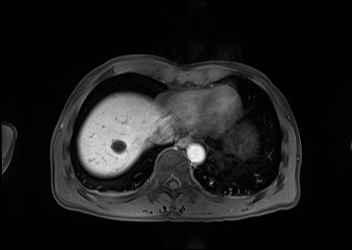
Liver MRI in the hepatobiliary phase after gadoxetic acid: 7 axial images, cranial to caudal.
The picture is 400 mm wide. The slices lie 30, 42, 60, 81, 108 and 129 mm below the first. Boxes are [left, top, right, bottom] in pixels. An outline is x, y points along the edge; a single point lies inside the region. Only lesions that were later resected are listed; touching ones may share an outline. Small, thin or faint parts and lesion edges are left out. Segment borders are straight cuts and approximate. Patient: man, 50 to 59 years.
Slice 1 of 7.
Shows segments 4, 7 and 8.
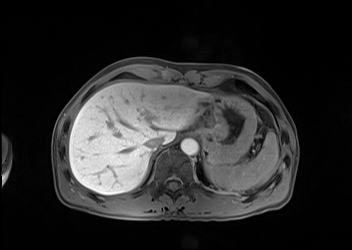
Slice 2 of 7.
Shows segments 1, 2, 4, 7 and 8.
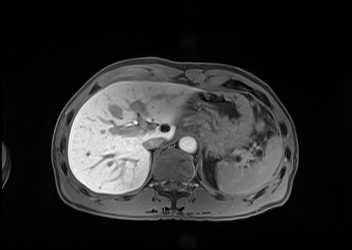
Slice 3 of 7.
Shows segments 1, 3, 4, 5 and 6.
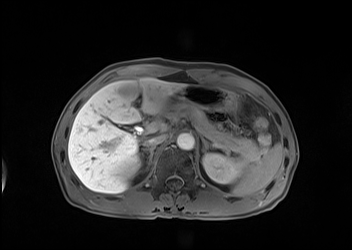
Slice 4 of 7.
Shows segments 3, 4, 5 and 6. Liver lesion at [118, 84, 136, 99], located in segment 4, measuring 22 mm on this slice, darker than the surrounding parenchyma.
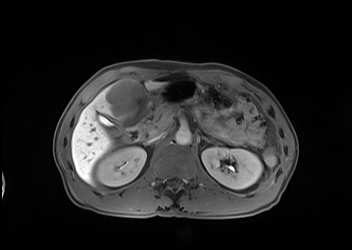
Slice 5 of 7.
Shows segments 3, 4, 5 and 6. Liver lesion at [105, 78, 145, 118], located in segment 4, 49 mm across on this slice, hypointense to the surrounding liver.
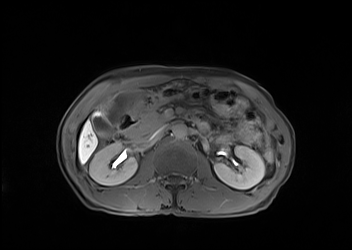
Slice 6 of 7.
Shows the liver.
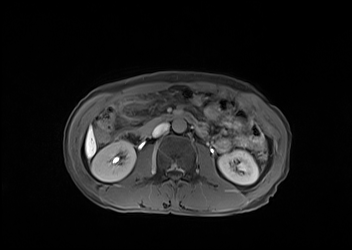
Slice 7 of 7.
Shows segment 6.
Overall: liver lesion in segment 4, up to 49 mm across; later resected. Pathology after resection: hepatocellular carcinoma.